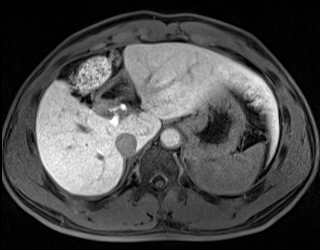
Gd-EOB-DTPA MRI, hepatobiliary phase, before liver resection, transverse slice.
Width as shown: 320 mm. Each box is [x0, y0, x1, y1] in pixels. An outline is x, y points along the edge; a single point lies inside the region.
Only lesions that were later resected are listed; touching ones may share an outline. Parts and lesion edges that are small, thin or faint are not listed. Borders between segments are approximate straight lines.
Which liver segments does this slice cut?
Segments I, III, VII and VIII.
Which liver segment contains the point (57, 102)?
Segment VIII.
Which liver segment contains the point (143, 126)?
Segment I.
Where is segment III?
Outline 160,43 184,43 206,49 257,76 270,91 276,105 278,134 273,152 271,153 272,134 265,99 249,86 225,84 190,111 169,118 160,119 146,111 126,68 124,52 130,45.